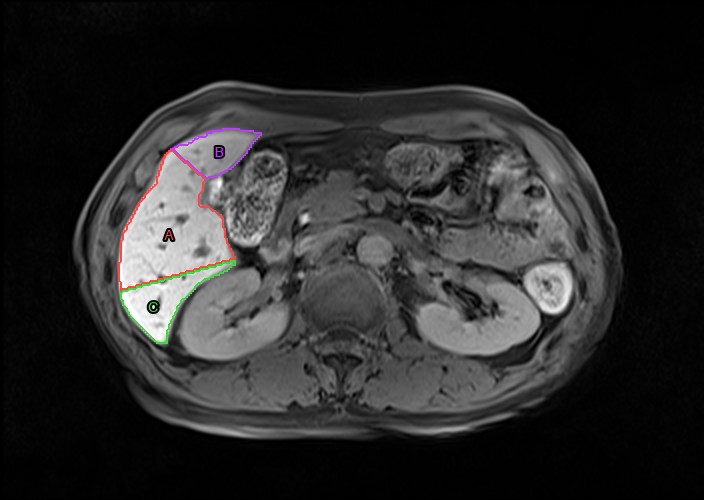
Preoperative liver MRI, hepatobiliary phase (gadoxetate), axial image, with lettered outlines.
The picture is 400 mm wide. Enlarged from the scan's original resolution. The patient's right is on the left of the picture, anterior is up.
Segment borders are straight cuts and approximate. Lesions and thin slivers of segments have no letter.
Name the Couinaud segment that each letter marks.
A: Couinaud segment V
B: Couinaud segment IV
C: Couinaud segment VI